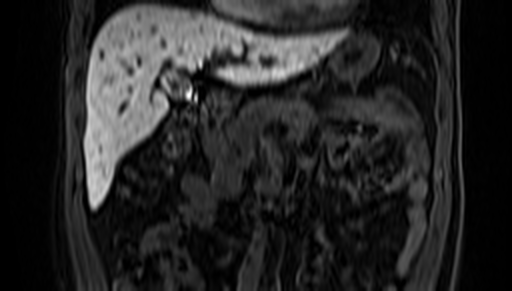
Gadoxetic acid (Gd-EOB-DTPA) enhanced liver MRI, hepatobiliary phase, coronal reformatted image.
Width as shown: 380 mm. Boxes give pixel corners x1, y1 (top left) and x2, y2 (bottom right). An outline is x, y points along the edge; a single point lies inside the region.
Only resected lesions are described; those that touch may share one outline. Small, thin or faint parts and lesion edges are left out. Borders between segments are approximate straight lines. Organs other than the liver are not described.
Segment II (left lateral section, superior) lies at (239, 42). Segment III (left lateral section, inferior) lies at (242, 70). Segment IV (left medial section) is seen at (198, 36). Segment V (right anterior section, inferior): (120, 113). Segment VIII (right anterior section, superior): (137, 42).
No resected lesion lies on this slice.